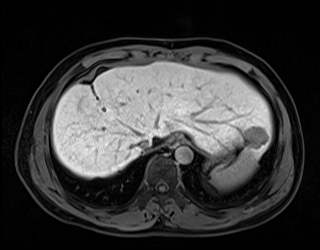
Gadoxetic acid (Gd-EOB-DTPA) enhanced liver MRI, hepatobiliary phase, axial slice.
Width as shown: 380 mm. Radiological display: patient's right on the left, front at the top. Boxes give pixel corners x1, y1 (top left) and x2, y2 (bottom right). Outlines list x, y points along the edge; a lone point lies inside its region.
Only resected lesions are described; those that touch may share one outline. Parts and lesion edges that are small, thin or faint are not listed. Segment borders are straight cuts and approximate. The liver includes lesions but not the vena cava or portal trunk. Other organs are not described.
{"liver": "outline 155,62 172,62 239,77 263,99 268,109 270,140 266,148 257,157 240,143 210,152 199,146 190,133 179,129 163,136 154,135 151,144 142,138 137,143 139,154 106,175 88,177 66,166 55,150 53,133 56,109 63,95 75,85 92,86 100,74 113,68", "spleen": "outline 248,153 252,155 255,161 254,170 248,176 237,184 226,188 220,188 212,180 212,176 219,171 222,171 223,169 232,166", "lesion": "outline 251,126 264,127 266,132 269,135 269,139 267,141 267,143 259,149 248,149 246,147 242,146 242,134 246,129; in S2; 36 mm across on this slice; hypointense to the surrounding liver"}